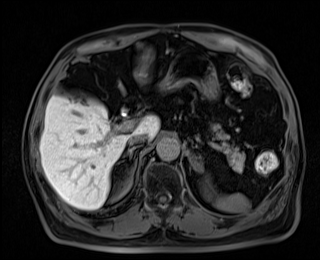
Hepatobiliary-phase MRI of the liver with Gd-EOB-DTPA, axial image.
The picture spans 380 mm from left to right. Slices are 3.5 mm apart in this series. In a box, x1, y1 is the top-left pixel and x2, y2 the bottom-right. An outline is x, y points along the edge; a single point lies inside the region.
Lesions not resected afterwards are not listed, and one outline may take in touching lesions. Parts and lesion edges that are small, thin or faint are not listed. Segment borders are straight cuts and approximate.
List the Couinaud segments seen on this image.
Segments I, IV, V and VI.
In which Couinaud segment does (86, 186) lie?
Segment VI.
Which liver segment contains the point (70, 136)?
Segment V.
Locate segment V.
Outline 50,98 107,125 108,128 117,135 128,135 122,153 115,156 45,167 41,160 40,142 45,129 46,109.
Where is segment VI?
Outline 116,156 119,156 111,170 108,196 101,206 94,210 82,210 71,205 58,193 44,173 45,168.